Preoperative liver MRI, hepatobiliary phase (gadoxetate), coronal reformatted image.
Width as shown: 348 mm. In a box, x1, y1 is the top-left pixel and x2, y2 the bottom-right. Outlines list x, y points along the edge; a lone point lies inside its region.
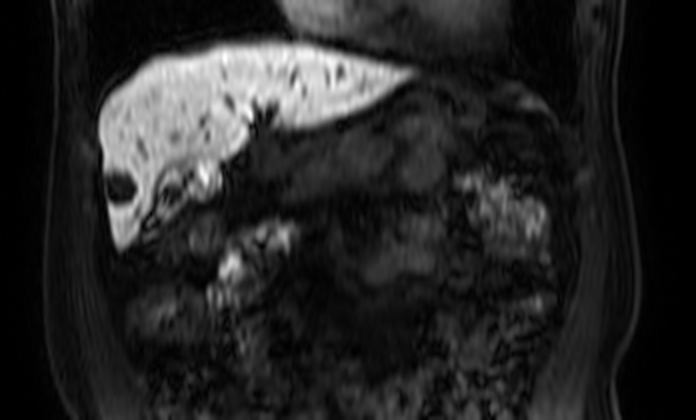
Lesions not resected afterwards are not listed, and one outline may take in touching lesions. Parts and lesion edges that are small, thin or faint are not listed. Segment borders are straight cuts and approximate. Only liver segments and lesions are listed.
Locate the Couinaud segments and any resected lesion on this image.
S2: outline 266,40 350,48 347,56 368,56 379,64 406,64 421,74 405,79 394,91 377,99 374,107 361,107 358,115 276,115 274,111 264,111 260,102 264,94 262,45. S3 lies at outline 275,116 337,116 339,122 328,127 287,127 279,131 274,123 268,122. S4 lies at outline 242,40 265,40 261,45 263,94 259,101 263,111 249,121 245,129 249,138 239,145 238,151 231,151 229,158 224,159 222,81 234,57 244,46. S5 occupies outline 102,148 223,148 223,159 171,159 167,170 153,177 151,190 155,194 147,197 149,202 137,217 137,230 129,246 121,251 112,242 110,217 106,214 102,178 106,161. S8 is seen at outline 217,40 241,40 243,45 221,81 223,147 102,147 96,134 100,130 100,109 110,102 108,97 115,88 157,56 167,52 206,52. The lesion occupies x1=104 y1=160 x2=143 y2=211, lying in S5, longest diameter 28 mm here.